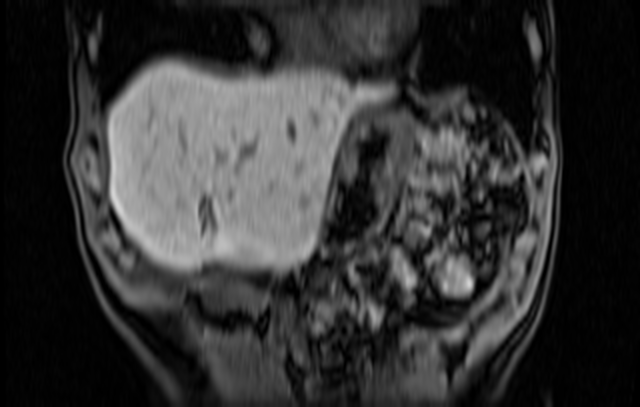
Liver MRI in the hepatobiliary phase after gadoxetic acid, coronal reconstruction from the axial series.
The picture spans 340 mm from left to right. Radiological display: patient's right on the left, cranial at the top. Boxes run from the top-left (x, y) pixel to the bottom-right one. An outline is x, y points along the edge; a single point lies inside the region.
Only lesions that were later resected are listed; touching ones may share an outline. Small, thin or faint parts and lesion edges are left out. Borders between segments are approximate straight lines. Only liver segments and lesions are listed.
S2 lies at (224, 68) to (397, 152). S3 is seen at (198, 153) to (333, 276). S4: outline 164,57 232,79 223,94 239,114 197,210 203,241 192,265 153,259 122,224 110,190 108,120 114,103 143,68.